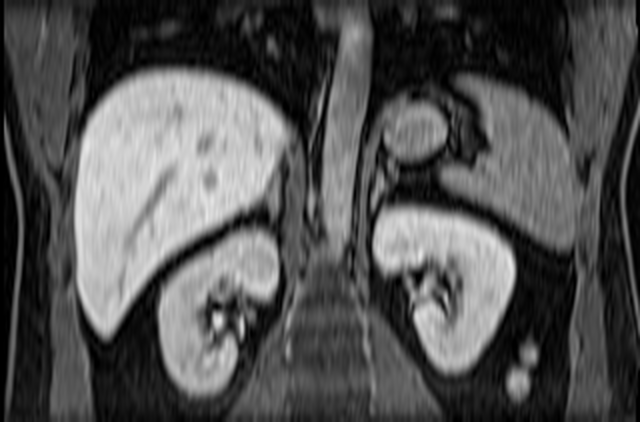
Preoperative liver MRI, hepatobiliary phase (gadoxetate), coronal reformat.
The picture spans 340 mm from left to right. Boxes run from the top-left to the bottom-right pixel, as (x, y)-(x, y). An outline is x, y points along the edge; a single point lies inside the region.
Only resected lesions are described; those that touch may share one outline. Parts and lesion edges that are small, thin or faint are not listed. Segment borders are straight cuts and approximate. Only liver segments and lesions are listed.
Segment VI: outline (77, 191) (258, 191) (259, 196) (163, 256) (135, 291) (111, 334) (101, 335) (80, 295). Segment VII lies at outline (163, 66) (182, 66) (185, 73) (218, 73) (221, 79) (234, 79) (237, 86) (248, 86) (259, 99) (267, 100) (279, 120) (279, 136) (262, 190) (78, 190) (84, 133) (102, 100) (125, 79) (134, 79) (137, 73) (160, 73).
No resected lesion lies on this slice.